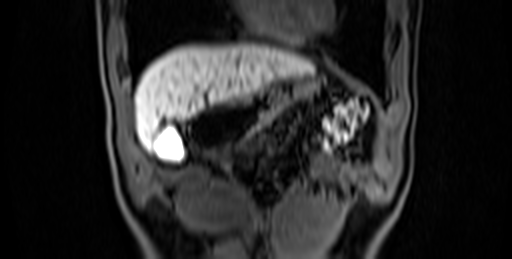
Gd-EOB-DTPA MRI, hepatobiliary phase, before liver resection, coronal reformat.
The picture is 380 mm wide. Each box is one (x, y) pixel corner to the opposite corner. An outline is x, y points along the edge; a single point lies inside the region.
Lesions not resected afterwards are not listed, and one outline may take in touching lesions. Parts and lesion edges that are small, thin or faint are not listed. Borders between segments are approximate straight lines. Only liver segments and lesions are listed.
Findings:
- Couinaud segment II: outline 226,45 273,45 275,49 287,49 289,53 305,57 313,67 310,72 299,72 296,76 224,76
- Couinaud segment III: outline 223,77 275,77 275,79 269,80 246,96 237,96 234,100 219,100 217,104 210,104 210,94
- Couinaud segment IV: outline 184,45 225,45 225,71 199,112 193,112 183,120 178,116 163,116 156,124 146,106 142,104 138,86 146,69 158,57 164,57 172,49 182,49
- Couinaud segment V: outline 137,93 141,104 145,106 151,120 155,122 155,128 151,134 151,140 148,141 146,145 144,144 143,141 140,140 138,136 138,130 136,128 136,94
No lesion that was later resected is cut by this slice.